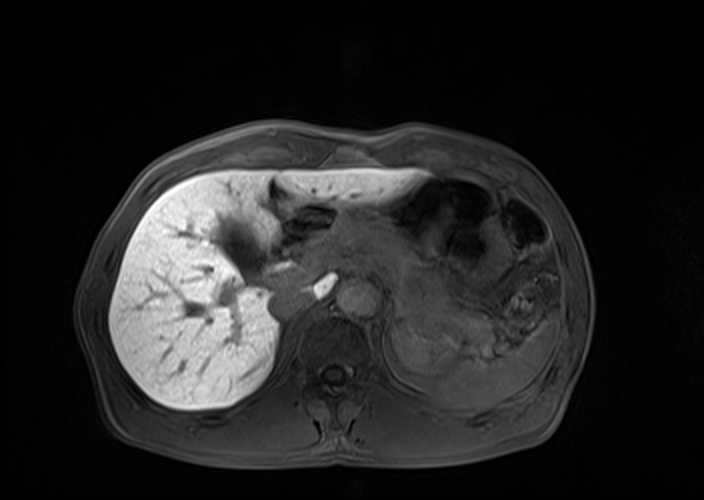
Hepatobiliary-phase MRI of the liver with Gd-EOB-DTPA, transverse slice.
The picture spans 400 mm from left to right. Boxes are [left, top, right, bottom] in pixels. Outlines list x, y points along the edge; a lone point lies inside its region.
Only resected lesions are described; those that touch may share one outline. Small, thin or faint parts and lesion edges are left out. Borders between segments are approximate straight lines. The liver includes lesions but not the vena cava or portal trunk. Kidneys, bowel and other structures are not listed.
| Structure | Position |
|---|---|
| liver | outline 350,168 411,168 419,175 401,195 377,201 302,199 274,175 261,202 277,226 271,239 258,239 237,221 215,226 213,243 244,288 267,294 267,311 277,324 271,367 261,383 223,407 178,409 150,397 122,365 108,323 126,248 150,206 174,186 210,172 and box [312, 274, 335, 297] |
| spleen | outline 546,324 553,326 551,353 543,369 515,393 489,405 452,405 442,393 444,372 452,366 497,362 |
This slice passes through no resected lesion.